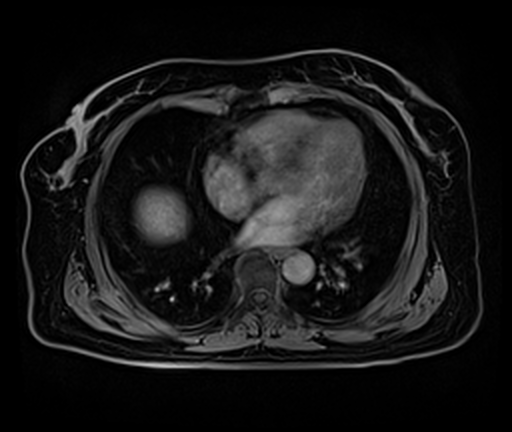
Gd-EOB-DTPA MRI, hepatobiliary phase, before liver resection, axial slice.
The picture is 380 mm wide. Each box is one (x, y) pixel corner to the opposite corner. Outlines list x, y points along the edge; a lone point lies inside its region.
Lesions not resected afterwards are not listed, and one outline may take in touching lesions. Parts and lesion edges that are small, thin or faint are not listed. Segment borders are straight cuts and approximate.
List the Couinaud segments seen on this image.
Segments IV and VIII.
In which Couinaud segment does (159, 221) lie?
Segment VIII.